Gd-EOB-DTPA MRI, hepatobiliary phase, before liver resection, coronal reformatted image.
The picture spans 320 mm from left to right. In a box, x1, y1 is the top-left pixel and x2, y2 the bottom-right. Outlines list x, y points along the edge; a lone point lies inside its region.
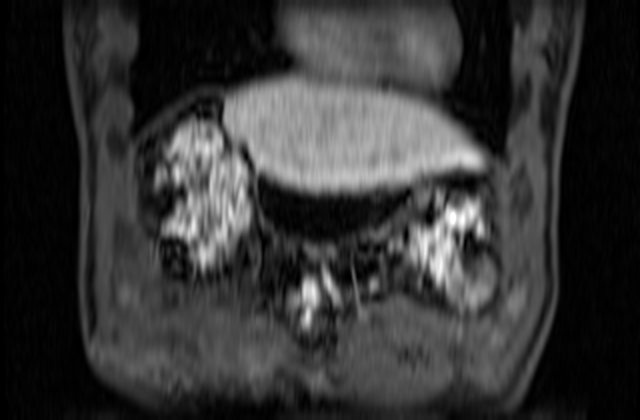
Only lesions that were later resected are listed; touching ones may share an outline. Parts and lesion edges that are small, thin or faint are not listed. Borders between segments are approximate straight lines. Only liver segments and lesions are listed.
Segment 2 occupies outline 301,84 358,84 361,91 396,91 399,98 418,98 421,105 432,105 441,119 456,126 461,139 254,139 255,133 270,133 286,117. Segment 3: outline 253,139 466,140 477,159 472,167 435,167 432,174 409,174 406,181 375,181 372,188 293,188 290,181 277,181 274,174 265,174 252,159 248,140. Segment 4 lies at outline 275,77 296,77 299,85 285,117 270,132 255,132 252,139 233,139 224,124 226,99 232,98 235,91 246,91 249,84 272,84.
No lesion that was later resected is cut by this slice.